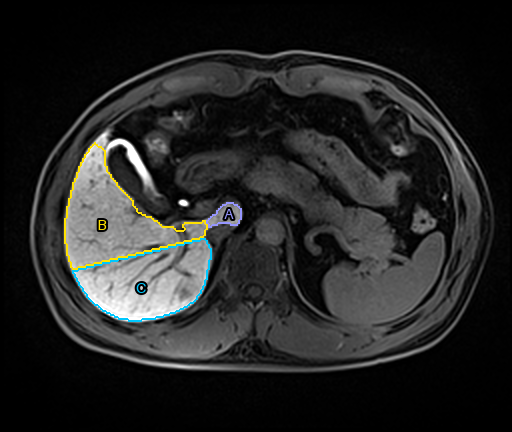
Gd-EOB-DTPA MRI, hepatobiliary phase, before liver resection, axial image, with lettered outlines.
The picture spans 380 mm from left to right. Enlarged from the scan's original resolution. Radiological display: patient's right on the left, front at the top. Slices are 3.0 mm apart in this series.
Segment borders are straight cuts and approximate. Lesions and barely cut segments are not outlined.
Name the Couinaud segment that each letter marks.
A: segment I
B: segment V
C: segment VI